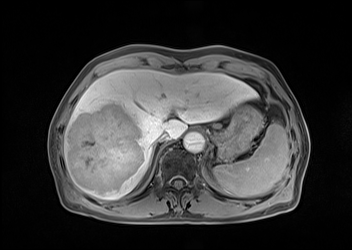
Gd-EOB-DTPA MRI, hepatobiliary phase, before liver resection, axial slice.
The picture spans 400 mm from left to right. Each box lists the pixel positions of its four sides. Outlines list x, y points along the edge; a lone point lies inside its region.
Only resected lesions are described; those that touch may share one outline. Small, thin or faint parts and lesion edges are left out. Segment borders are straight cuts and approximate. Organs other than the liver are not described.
{"segment I (caudate lobe)": "left=161, top=119, right=187, bottom=138", "segment II (left lateral section, superior)": "left=176, top=72, right=258, bottom=123", "segment IV (left medial section)": "outline (119, 70) (152, 70) (176, 76) (175, 111) (173, 109) (167, 115) (166, 119) (161, 122) (107, 76) (108, 74)", "segment VII (right posterior section, superior)": "outline (153, 141) (146, 169) (136, 184) (128, 192) (118, 198) (101, 198) (96, 196) (75, 184) (71, 178) (67, 166) (69, 163)", "segment VIII (right anterior section, superior)": "outline (104, 76) (106, 76) (141, 107) (158, 120) (160, 122) (161, 133) (152, 141) (67, 163) (65, 156) (66, 135) (74, 111) (88, 88) (95, 81)", "liver lesion": "left=65, top=103, right=143, bottom=195; in segments VII and VIII; measuring 107 mm on this slice"}